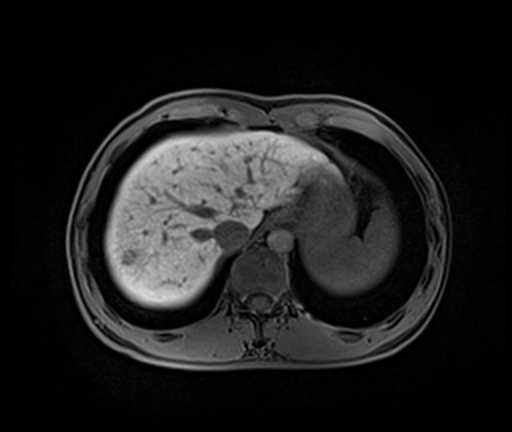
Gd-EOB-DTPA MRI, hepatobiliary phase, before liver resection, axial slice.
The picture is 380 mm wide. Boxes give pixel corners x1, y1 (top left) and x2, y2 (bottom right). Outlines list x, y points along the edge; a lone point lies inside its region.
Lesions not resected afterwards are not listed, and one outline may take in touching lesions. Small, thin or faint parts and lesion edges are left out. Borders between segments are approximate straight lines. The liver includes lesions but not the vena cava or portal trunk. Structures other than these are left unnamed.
Liver: outline 258,130 291,136 307,144 323,154 333,169 320,167 311,175 298,179 293,197 264,209 253,229 233,219 222,219 211,231 204,233 215,240 221,253 205,285 185,303 150,305 130,297 116,281 106,253 110,212 130,168 150,148 174,136. The spleen lies at outline 382,210 395,222 395,255 389,267 373,283 361,289 334,291 322,285 314,277 306,259 304,236 313,234 320,242 341,242 346,238 361,240 374,216. The focal liver lesion lies at outline 124,250 135,250 137,252 137,259 131,265 122,265, lying in segment 7, measuring 14 mm on this slice, darker than the surrounding parenchyma.